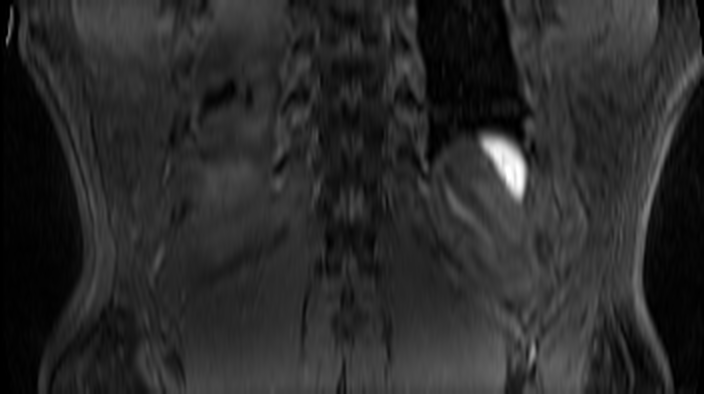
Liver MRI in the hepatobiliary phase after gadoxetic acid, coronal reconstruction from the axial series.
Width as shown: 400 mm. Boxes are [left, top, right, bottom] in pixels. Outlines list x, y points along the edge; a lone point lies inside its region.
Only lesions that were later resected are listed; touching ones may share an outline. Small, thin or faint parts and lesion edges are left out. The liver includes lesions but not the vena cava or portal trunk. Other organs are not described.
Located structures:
- Liver: point (231, 181) and outline 479,135 502,135 505,142 515,143 519,152 527,161 522,202 515,202 512,196 506,195 504,180 498,177 490,155 482,152 478,140